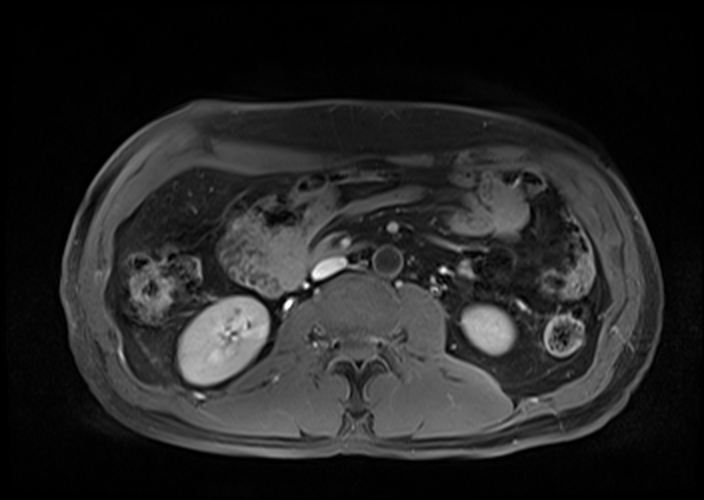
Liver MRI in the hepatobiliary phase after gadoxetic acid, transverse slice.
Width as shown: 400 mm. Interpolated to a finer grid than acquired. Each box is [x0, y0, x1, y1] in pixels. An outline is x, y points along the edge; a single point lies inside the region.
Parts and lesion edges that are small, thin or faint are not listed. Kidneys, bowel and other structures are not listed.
{"right paraspinal musculature": "[200, 372, 347, 435]", "left paraspinal musculature": "[366, 366, 509, 435]"}